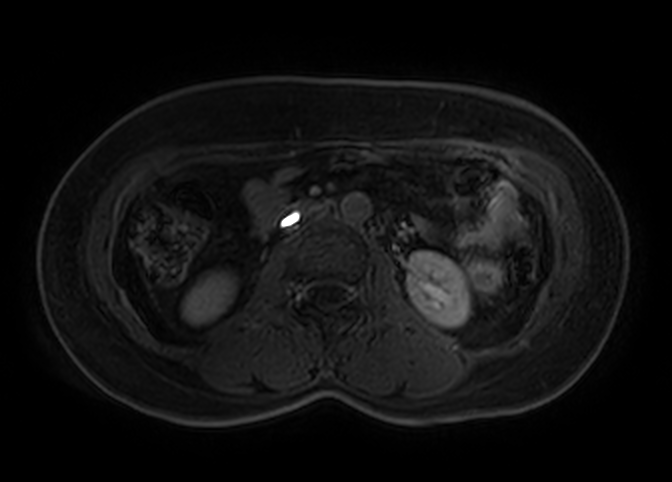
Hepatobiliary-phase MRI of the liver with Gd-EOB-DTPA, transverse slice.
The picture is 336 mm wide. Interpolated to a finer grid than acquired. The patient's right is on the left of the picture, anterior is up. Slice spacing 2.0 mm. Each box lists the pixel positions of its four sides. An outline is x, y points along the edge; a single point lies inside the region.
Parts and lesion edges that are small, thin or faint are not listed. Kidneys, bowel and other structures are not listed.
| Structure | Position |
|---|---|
| right paraspinal musculature | outline (258, 320) (277, 328) (286, 340) (294, 330) (309, 332) (313, 345) (321, 348) (321, 361) (307, 366) (311, 375) (283, 389) (270, 389) (259, 379) (252, 379) (251, 391) (218, 391) (202, 377) (202, 360) (226, 332) |
| left paraspinal musculature | outline (388, 328) (433, 340) (453, 352) (463, 362) (461, 377) (433, 397) (408, 397) (403, 383) (387, 397) (378, 397) (348, 383) (336, 369) (338, 364) (346, 363) (348, 355) (336, 351) (340, 340) (353, 336) (369, 348) |